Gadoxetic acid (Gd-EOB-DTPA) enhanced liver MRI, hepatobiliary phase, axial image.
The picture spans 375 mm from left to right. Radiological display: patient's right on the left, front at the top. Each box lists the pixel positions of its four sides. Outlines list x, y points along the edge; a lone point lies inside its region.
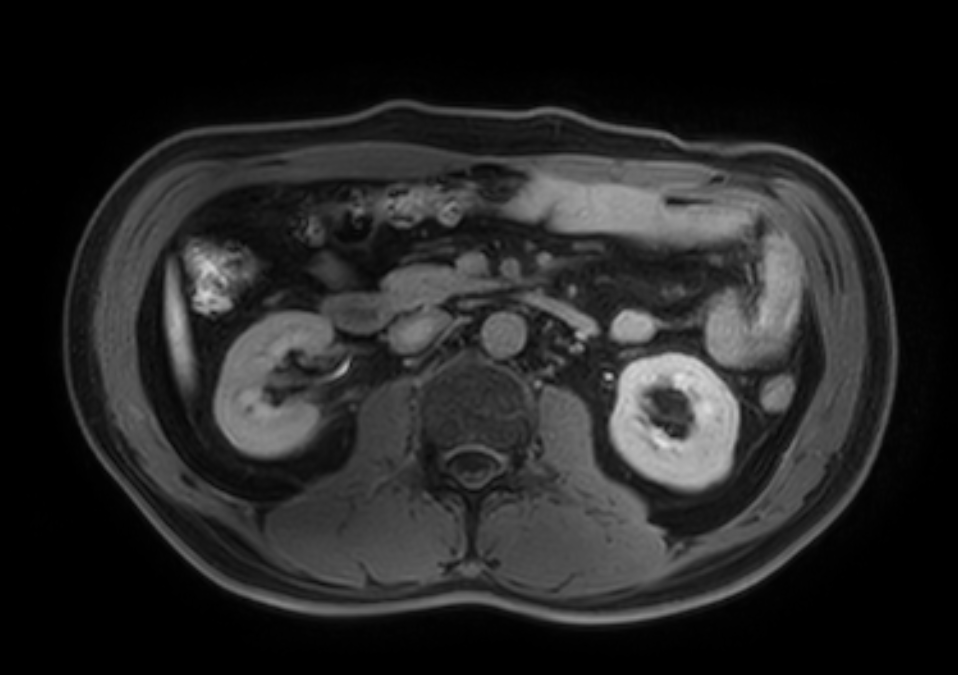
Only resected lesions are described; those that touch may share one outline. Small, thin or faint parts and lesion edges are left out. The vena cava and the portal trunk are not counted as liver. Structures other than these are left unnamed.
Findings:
- Liver: outline (177, 260) (179, 260) (179, 303) (188, 345) (188, 391) (178, 384) (164, 324) (166, 271) (168, 266)
- Right paraspinal muscle group (erector spinae): outline (383, 483) (409, 486) (456, 515) (462, 529) (462, 557) (430, 578) (381, 583) (369, 577) (357, 587) (312, 575) (280, 556) (271, 544) (266, 530) (269, 516) (284, 510) (300, 512) (330, 499) (357, 500)
- Left paraspinal muscle group (erector spinae): outline (559, 489) (663, 534) (662, 563) (622, 586) (603, 589) (544, 589) (503, 576) (494, 559) (478, 552) (477, 526) (498, 507)
No resected lesion lies on this slice.